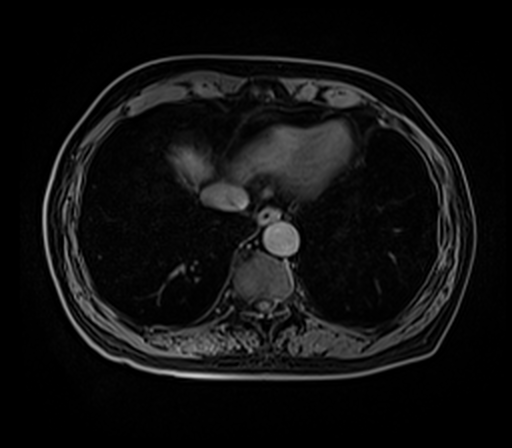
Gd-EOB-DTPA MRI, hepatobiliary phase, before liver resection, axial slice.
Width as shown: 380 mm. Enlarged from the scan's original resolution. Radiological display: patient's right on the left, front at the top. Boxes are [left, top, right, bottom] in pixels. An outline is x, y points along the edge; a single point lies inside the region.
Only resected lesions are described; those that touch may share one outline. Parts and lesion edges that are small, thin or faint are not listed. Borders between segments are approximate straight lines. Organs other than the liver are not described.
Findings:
- Segment IV: (188, 156)
No resected lesion lies on this slice.